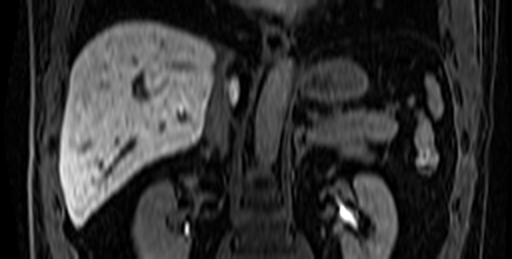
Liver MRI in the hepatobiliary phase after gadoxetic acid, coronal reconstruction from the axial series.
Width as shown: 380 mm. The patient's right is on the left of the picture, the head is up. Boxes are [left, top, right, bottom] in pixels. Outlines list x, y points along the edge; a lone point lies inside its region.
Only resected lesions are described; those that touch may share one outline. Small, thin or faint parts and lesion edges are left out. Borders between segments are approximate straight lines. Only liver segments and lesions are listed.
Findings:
- Segment V (right anterior section, inferior): [60, 97, 207, 226]
- Segment VIII (right anterior section, superior): [68, 20, 213, 96]
No resected lesion lies on this slice.